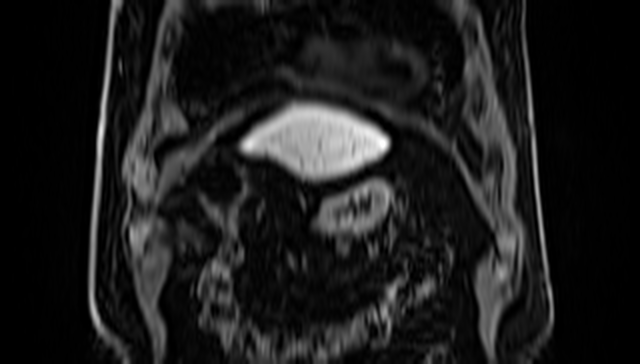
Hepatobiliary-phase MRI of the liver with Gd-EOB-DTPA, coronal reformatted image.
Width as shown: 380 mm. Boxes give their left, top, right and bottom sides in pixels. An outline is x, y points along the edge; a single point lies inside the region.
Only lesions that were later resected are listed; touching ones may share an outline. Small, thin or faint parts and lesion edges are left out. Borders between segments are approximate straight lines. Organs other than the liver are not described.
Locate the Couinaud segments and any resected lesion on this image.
Segment II (left lateral section, superior) lies at outline (299, 101) (358, 111) (361, 116) (376, 121) (389, 141) (287, 141) (290, 107). Segment III (left lateral section, inferior) lies at outline (285, 141) (389, 142) (391, 150) (362, 171) (353, 171) (340, 181) (325, 181) (322, 186) (315, 186) (312, 181) (301, 181) (298, 176) (291, 176) (276, 161) (270, 160) (270, 147). Segment IV (left medial section) lies at outline (281, 106) (289, 107) (289, 135) (276, 146) (270, 146) (256, 161) (252, 156) (245, 156) (242, 147) (246, 142) (242, 137) (248, 137) (251, 131) (256, 130) (257, 121) (262, 121) (265, 116) (274, 116).
No lesion that was later resected is cut by this slice.